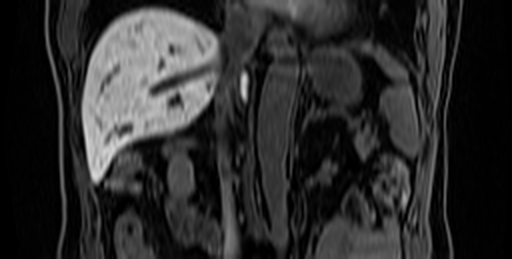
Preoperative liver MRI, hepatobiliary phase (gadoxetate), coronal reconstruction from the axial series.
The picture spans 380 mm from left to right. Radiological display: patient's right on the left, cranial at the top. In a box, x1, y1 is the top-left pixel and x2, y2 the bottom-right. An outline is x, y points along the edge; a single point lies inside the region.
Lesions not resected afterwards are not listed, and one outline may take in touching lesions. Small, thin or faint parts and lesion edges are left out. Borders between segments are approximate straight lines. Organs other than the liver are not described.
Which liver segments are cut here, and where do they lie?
Segment V: outline 86,81 215,83 203,108 187,124 171,128 168,133 154,133 152,137 138,137 136,141 128,141 111,154 99,180 95,181 88,164 86,134 82,120. Segment VIII: outline 135,8 172,8 182,16 188,16 196,24 208,28 217,41 221,57 217,79 86,80 88,65 100,37 119,16 125,16.
This slice passes through no resected lesion.